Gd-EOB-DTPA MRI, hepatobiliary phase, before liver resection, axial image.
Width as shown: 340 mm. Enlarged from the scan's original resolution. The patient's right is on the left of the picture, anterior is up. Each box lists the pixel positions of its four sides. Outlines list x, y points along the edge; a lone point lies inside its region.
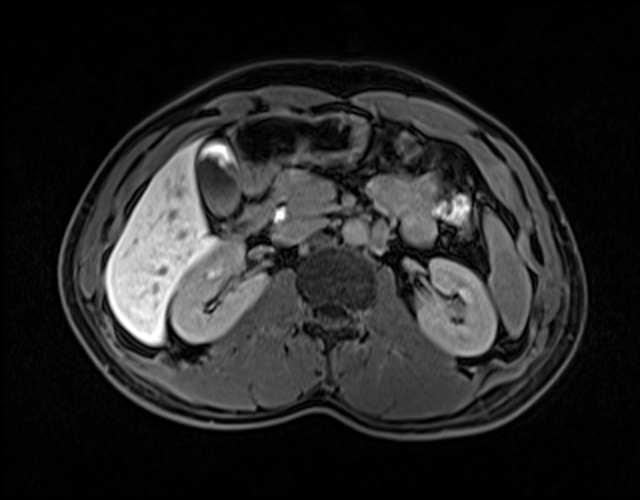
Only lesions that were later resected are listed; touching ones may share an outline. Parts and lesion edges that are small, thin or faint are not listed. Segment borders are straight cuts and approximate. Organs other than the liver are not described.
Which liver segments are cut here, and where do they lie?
Segment V lies at (169, 212). Segment VI lies at (141, 278).